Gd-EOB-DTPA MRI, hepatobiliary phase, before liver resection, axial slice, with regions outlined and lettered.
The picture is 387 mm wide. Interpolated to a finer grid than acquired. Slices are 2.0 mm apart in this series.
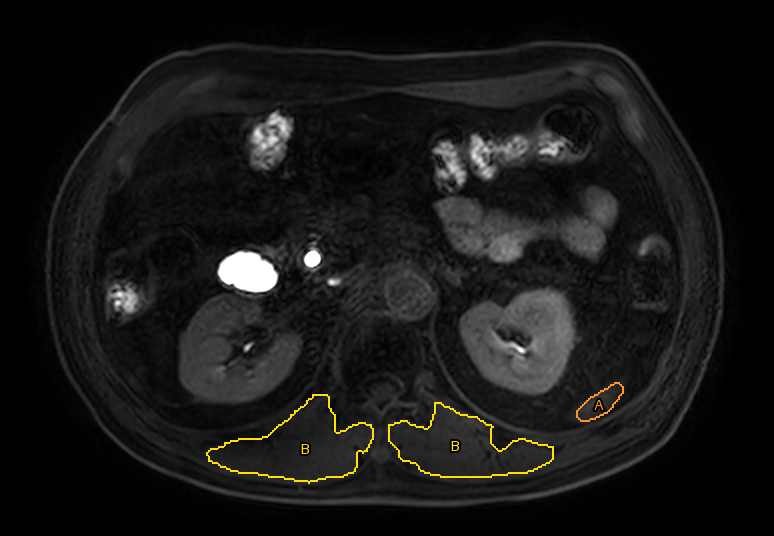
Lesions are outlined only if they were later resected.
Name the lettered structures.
A: spleen
B: paraspinal musculature